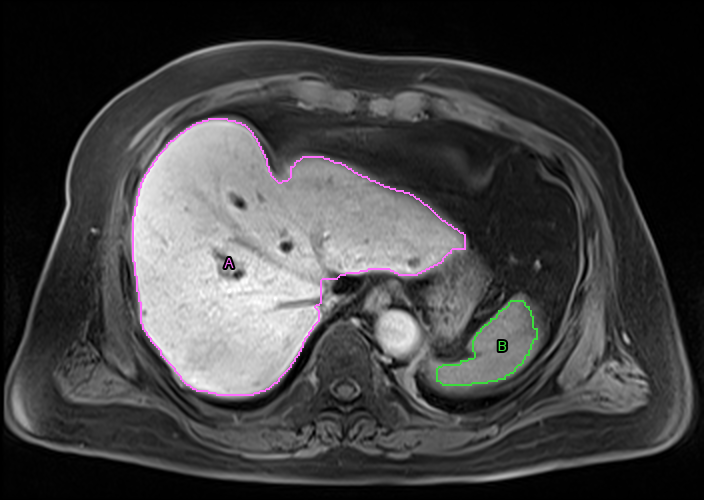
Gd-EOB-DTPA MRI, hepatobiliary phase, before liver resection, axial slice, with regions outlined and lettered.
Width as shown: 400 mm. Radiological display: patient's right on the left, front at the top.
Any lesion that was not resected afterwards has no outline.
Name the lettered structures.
A: liver
B: spleen